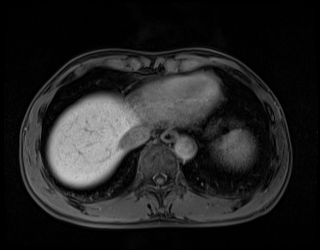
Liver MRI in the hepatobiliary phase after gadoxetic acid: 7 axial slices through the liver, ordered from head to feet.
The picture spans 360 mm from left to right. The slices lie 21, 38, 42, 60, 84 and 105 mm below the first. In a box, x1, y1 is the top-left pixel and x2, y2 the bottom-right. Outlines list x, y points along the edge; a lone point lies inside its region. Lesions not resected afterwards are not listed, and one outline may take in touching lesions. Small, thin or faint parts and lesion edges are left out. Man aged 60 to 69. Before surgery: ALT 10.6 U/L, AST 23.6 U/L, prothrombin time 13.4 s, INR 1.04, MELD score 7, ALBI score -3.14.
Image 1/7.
Shows the liver.
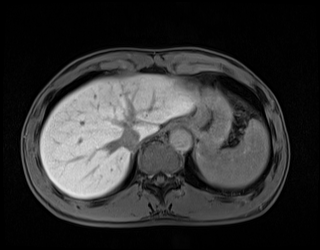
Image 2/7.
Shows the liver.
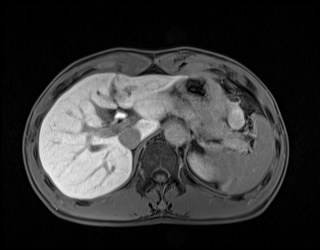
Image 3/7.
Shows the liver. Focal liver lesion at x1=65 y1=109 x2=72 y2=116, 9 mm across on this slice.
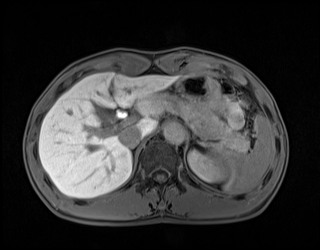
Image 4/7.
Shows the liver. Focal liver lesion at x1=65 y1=107 x2=73 y2=116, longest diameter 11 mm here, hypointense to the surrounding liver.
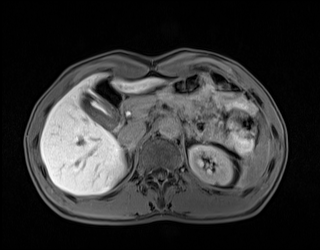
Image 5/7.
Shows the liver.
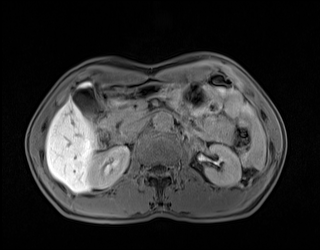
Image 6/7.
Shows the liver.
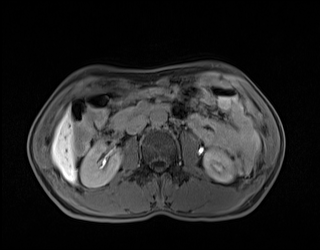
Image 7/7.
Shows the liver.
Overall: focal liver lesion, up to 11 mm across; later resected. Pathology after resection: hepatocellular carcinoma. Pathology of the surrounding liver: fibrosis or cirrhosis.
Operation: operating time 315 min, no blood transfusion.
No post-hepatectomy liver failure of grade B or C was recorded.